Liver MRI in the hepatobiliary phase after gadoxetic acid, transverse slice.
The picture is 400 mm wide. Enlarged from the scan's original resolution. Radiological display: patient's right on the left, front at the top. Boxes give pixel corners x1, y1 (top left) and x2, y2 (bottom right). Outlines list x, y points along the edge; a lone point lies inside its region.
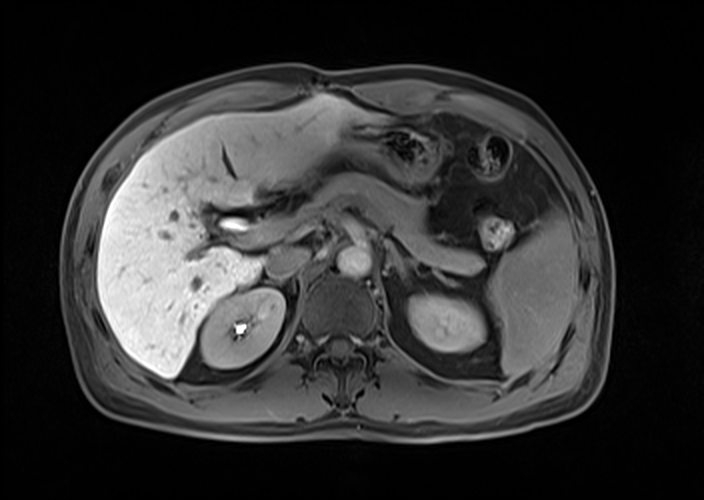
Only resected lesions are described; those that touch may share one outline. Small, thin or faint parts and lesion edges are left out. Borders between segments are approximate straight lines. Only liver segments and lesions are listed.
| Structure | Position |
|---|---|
| Couinaud segment III | (273, 146) |
| Couinaud segment IV | (201, 153) |
| Couinaud segment V | (153, 227) |
| Couinaud segment VI | (155, 319) |